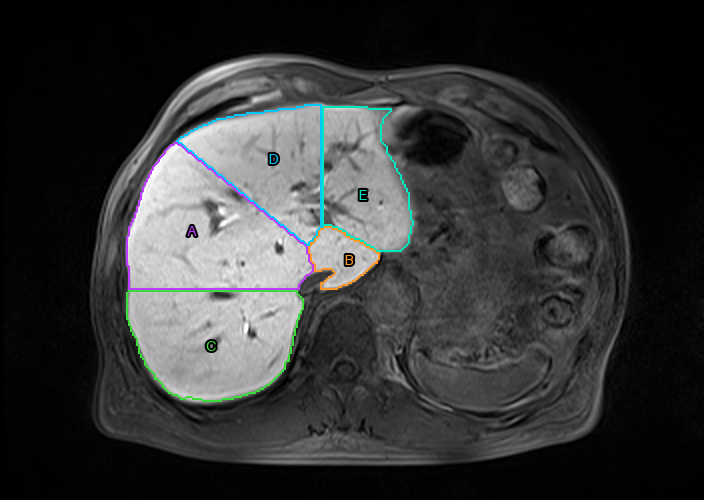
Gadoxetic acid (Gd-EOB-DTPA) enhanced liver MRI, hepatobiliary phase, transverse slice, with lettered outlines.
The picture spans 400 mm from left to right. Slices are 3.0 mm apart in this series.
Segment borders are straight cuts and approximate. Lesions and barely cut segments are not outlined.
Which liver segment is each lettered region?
A: Couinaud segment VIII
B: Couinaud segment I
C: Couinaud segment VII
D: Couinaud segment IV
E: Couinaud segment II